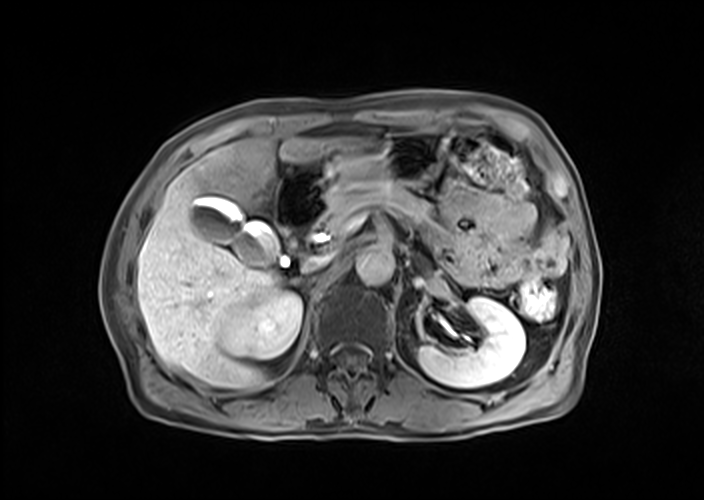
Gd-EOB-DTPA MRI, hepatobiliary phase, before liver resection, transverse slice.
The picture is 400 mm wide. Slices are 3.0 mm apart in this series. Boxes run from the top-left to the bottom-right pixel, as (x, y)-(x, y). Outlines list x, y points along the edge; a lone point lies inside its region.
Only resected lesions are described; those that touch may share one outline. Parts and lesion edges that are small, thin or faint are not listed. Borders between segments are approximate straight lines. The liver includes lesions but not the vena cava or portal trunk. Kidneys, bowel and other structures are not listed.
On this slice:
- Liver: outline (242, 142) (263, 142) (273, 154) (275, 173) (263, 184) (261, 205) (248, 215) (225, 193) (200, 193) (189, 198) (189, 223) (195, 235) (265, 276) (257, 289) (223, 318) (215, 338) (217, 349) (228, 360) (257, 372) (261, 381) (224, 387) (160, 355) (140, 305) (138, 272) (140, 252) (172, 182) (200, 158) and point (298, 149)
- Right paraspinal muscle group: outline (304, 376) (315, 378) (315, 389) (329, 398) (337, 416) (335, 421) (304, 419) (299, 423) (264, 423) (246, 421) (220, 409) (230, 400) (273, 400)
- Left paraspinal muscle group: (356, 376)-(481, 427)
This slice passes through no resected lesion.